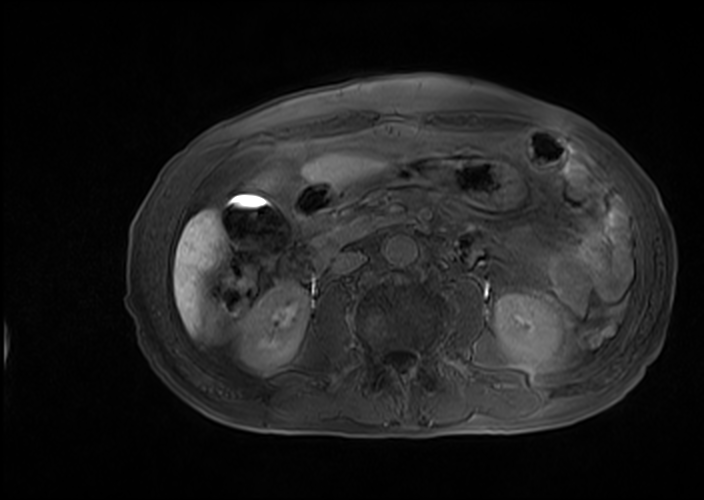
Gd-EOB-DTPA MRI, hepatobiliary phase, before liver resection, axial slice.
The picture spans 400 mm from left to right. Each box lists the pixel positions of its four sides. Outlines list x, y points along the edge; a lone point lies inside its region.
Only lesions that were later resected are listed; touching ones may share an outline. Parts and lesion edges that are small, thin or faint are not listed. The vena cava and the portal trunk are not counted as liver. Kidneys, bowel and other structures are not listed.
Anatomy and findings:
- Liver: box left=174, top=208, right=225, bottom=335 and point (264, 181) and box left=302, top=152, right=387, bottom=181
- Right paraspinal muscle group (erector spinae): (376, 406)
- Left paraspinal muscle group (erector spinae): (455, 398)